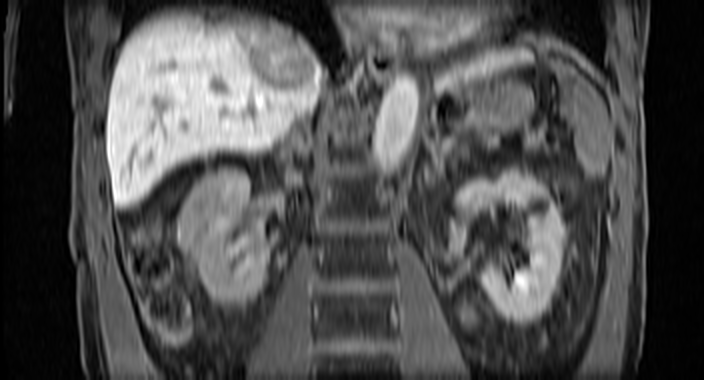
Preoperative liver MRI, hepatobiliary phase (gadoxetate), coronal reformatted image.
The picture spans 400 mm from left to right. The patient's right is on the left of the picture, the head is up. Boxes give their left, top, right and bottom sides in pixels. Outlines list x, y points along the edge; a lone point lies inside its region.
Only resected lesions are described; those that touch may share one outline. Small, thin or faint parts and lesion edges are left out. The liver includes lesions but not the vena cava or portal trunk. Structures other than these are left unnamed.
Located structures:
- Liver: outline (171, 5) (254, 5) (263, 16) (284, 21) (321, 59) (319, 93) (312, 105) (297, 106) (293, 125) (262, 152) (199, 152) (163, 173) (136, 205) (115, 205) (106, 156) (112, 69) (142, 17) (168, 11) and point (494, 63)
- Spleen: outline (553, 63) (566, 63) (569, 69) (577, 69) (579, 77) (593, 85) (607, 112) (607, 151) (598, 168) (589, 168) (580, 156) (576, 128) (564, 114) (562, 75) (554, 72)
- Liver lesion: outline (261, 32) (288, 32) (294, 37) (299, 43) (299, 51) (309, 54) (313, 83) (303, 83) (300, 89) (275, 89) (272, 83) (260, 83) (250, 72) (248, 59) (250, 43) (256, 42); measuring 42 mm on this slice; darker than the surrounding parenchyma